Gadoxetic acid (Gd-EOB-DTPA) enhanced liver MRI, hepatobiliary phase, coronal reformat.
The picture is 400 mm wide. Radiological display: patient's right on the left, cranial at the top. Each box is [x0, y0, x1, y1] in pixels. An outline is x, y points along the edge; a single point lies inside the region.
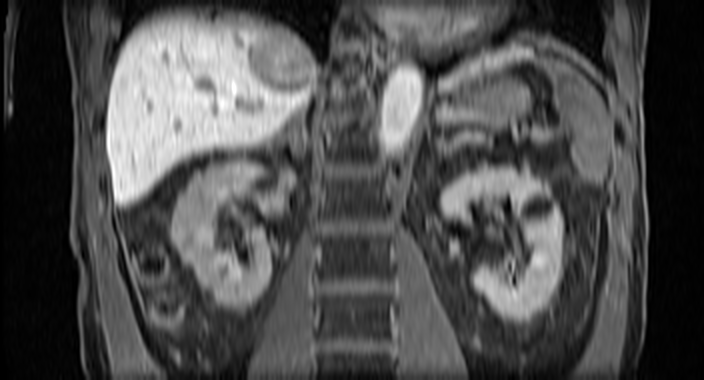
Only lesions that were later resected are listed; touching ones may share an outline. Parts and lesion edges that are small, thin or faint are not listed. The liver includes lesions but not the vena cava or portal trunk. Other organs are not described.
The liver occupies outline 175,5 250,5 259,16 288,26 315,59 317,72 311,85 311,98 306,105 293,106 283,130 277,131 271,141 259,141 256,147 197,152 194,157 185,157 182,163 174,163 134,205 115,205 106,156 110,64 124,51 124,43 145,16 152,16 154,11 172,11 and point (492, 63). The spleen occupies outline 539,63 570,63 573,69 579,69 599,96 603,114 607,117 607,162 595,178 586,178 580,172 576,154 572,151 576,133 564,120 560,101 556,98 554,75 547,68 539,68. Focal liver lesion: outline 259,32 290,32 291,40 297,43 297,51 306,53 313,64 313,83 305,83 302,89 293,89 290,94 277,94 270,83 255,78 248,67 248,43 254,42, longest diameter 43 mm here, hypointense to the surrounding liver.